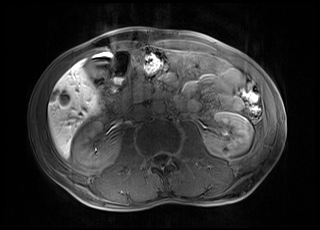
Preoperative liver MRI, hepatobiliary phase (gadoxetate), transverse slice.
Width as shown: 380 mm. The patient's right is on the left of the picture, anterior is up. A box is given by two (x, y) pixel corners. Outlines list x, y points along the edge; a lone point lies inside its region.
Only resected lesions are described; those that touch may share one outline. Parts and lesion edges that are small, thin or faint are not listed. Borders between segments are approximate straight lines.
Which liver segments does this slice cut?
Couinaud segments V and VI.
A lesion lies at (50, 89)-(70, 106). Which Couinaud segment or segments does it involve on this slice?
Couinaud segment V.
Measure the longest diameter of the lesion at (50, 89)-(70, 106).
About 26 mm.
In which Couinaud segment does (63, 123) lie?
Couinaud segment VI.
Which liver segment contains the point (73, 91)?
Couinaud segment V.
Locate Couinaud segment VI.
Outline (50, 108) (96, 112) (95, 114) (87, 117) (86, 120) (76, 127) (70, 140) (69, 153) (66, 157) (60, 152) (54, 140) (49, 122).
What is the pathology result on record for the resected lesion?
Solitary necrotic nodules of the liver.